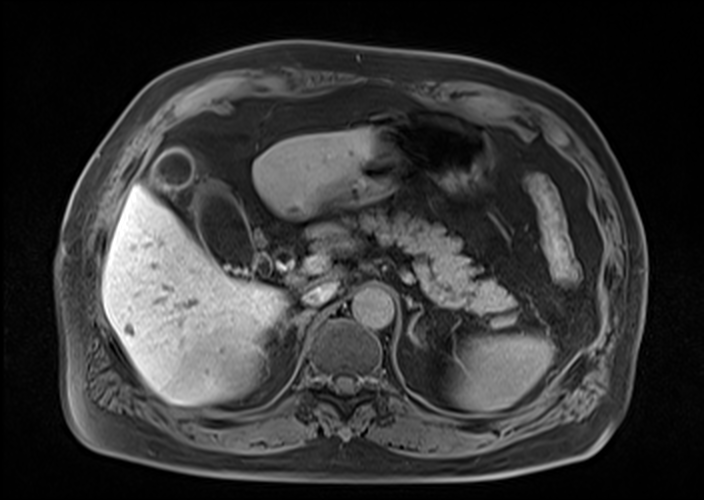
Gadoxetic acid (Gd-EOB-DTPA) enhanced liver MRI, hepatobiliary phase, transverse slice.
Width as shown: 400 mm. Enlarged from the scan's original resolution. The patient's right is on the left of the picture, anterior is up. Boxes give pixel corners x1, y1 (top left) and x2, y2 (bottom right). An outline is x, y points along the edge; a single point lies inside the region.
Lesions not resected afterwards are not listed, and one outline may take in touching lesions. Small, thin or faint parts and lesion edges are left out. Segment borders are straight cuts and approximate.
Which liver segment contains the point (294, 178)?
Segment III.
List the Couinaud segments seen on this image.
Segments III, V and VI.
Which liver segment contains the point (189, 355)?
Segment VI.